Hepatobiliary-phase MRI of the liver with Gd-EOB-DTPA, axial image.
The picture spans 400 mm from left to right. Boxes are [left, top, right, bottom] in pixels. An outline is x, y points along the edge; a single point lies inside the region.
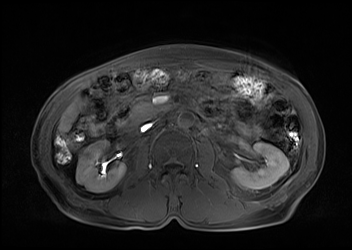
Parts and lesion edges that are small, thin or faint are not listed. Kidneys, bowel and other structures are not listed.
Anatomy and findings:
- Right back muscle group (paraspinal): outline 143,182 146,182 154,188 156,188 162,182 166,182 168,184 169,192 166,196 166,211 162,217 154,220 126,219 110,211 109,204 112,200 119,198 124,193 132,190
- Left back muscle group (paraspinal): outline 183,181 188,183 191,188 197,186 200,182 204,182 213,189 224,193 229,198 236,199 243,207 241,213 234,218 218,222 195,221 187,218 182,211 181,196 178,193 178,186